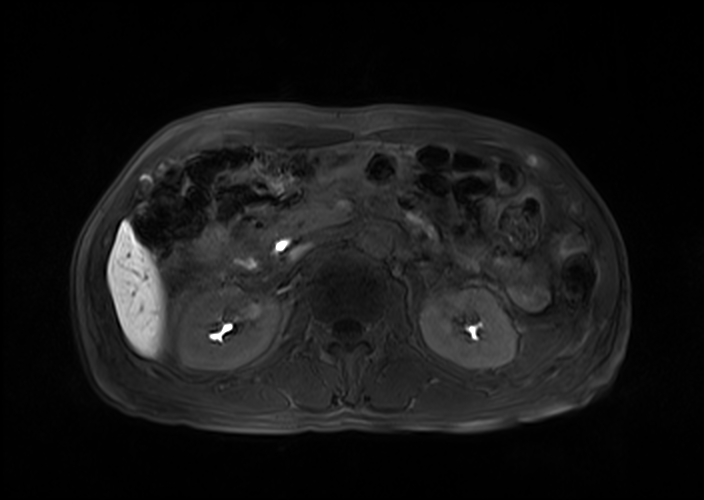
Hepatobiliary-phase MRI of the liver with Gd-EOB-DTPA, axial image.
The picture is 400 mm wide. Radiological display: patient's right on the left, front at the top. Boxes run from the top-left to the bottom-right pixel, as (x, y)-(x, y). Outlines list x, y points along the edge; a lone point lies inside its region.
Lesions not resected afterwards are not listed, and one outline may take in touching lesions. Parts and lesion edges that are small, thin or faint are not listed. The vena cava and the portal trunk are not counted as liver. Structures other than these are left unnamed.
The liver occupies (108, 222)-(165, 357). The right back muscle group (paraspinal) is seen at (298, 383). Left back muscle group (paraspinal): (406, 382).
No lesion that was later resected is cut by this slice.